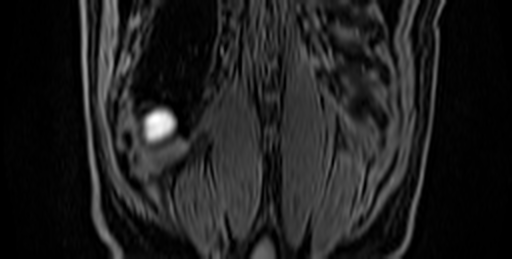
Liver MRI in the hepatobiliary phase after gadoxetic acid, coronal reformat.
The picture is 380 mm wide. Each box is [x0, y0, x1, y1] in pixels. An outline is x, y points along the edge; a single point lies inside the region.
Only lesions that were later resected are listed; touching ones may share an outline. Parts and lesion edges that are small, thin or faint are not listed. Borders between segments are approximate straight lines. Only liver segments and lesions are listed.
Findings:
- Segment VI: outline 149,113 172,113 173,116 169,120 178,121 179,124 170,133 141,133 140,130 146,128 144,118